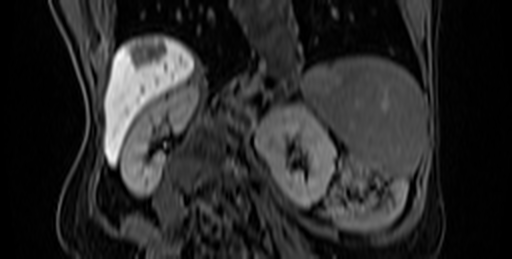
Gadoxetic acid (Gd-EOB-DTPA) enhanced liver MRI, hepatobiliary phase, coronal reformat.
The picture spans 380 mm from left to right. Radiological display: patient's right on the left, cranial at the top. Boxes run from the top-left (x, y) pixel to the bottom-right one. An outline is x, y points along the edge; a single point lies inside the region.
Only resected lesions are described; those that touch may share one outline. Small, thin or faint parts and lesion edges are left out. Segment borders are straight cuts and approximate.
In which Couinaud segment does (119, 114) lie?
Segment VI.
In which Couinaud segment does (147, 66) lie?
Segment VII.
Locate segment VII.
(106, 32) to (193, 100).
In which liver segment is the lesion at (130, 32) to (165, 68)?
Segment VII.
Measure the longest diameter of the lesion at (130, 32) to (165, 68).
About 30 mm.
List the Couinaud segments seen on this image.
Segments VI and VII.